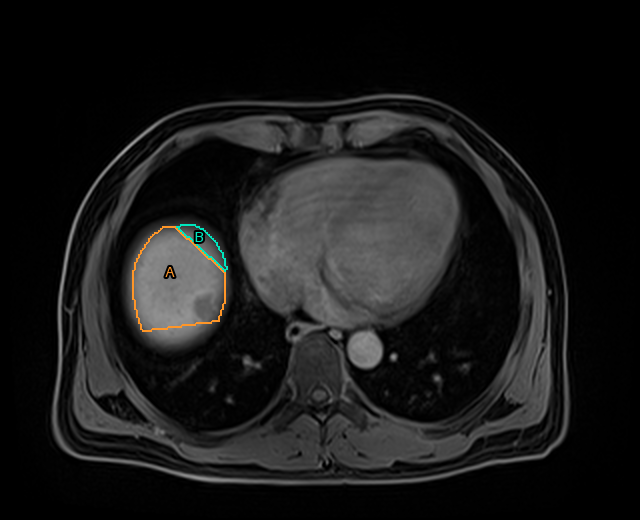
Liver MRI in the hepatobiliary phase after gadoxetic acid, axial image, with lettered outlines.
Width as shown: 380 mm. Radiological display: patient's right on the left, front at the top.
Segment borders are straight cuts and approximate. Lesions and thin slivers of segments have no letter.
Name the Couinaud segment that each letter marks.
A: S8
B: S4